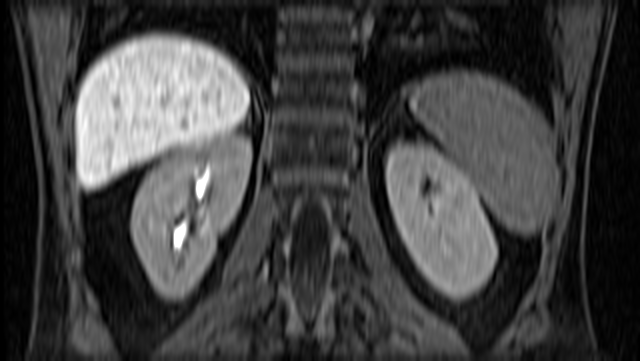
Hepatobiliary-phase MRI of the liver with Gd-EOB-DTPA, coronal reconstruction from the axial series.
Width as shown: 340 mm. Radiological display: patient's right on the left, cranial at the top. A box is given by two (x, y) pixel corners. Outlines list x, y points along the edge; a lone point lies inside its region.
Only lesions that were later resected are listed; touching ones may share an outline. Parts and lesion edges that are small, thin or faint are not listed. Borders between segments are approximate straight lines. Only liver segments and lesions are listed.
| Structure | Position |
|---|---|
| segment VI (right posterior section, inferior) | outline (77, 112) (243, 113) (243, 117) (228, 134) (217, 134) (214, 140) (179, 140) (176, 146) (167, 146) (154, 157) (145, 157) (142, 163) (131, 163) (96, 191) (87, 191) (76, 162) |
| segment VII (right posterior section, superior) | outline (143, 34) (180, 34) (182, 39) (196, 39) (199, 45) (210, 45) (213, 51) (226, 56) (247, 91) (245, 111) (79, 112) (82, 86) (90, 69) (117, 45) (124, 45) (127, 39) (141, 39) |